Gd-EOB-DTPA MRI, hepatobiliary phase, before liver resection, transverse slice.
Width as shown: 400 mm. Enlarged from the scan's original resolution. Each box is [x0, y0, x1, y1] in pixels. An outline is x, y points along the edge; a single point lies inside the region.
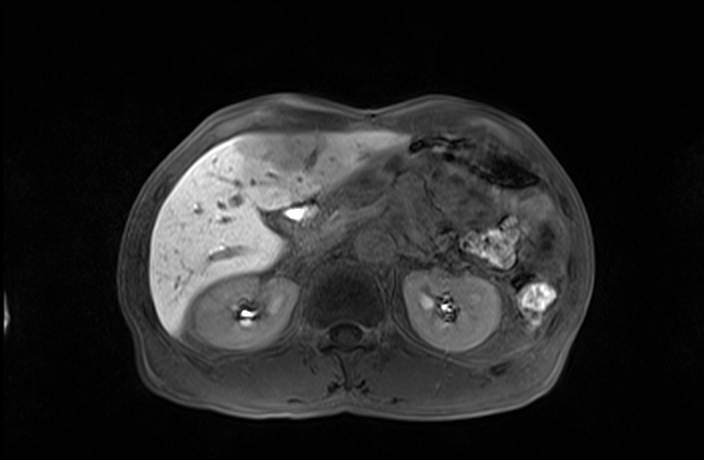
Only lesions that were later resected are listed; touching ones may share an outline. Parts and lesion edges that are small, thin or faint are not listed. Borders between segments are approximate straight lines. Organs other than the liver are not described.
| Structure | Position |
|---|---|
| S3 | [316, 132, 409, 191] |
| S4 | outline 258,130 283,130 315,138 317,191 313,195 279,209 260,209 256,205 220,157 216,146 232,136 |
| S5 | outline 214,146 261,210 263,225 281,238 281,257 150,249 152,230 164,198 188,168 |
| S6 | outline 150,250 193,250 275,259 263,271 224,277 196,293 183,314 179,337 172,337 162,327 152,303 148,275 |